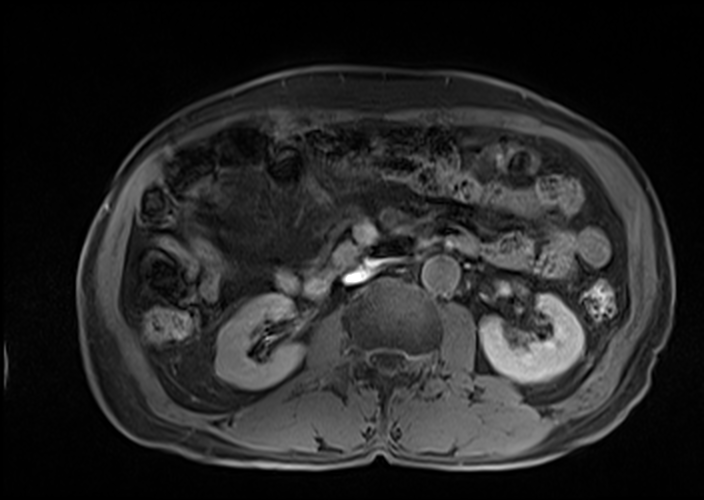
Liver MRI in the hepatobiliary phase after gadoxetic acid, axial image.
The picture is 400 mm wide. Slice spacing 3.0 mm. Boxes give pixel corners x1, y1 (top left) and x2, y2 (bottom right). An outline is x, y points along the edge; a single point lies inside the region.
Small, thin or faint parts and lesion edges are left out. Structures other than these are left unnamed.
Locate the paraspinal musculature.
The right paraspinal musculature occupies x1=230 y1=390 x2=375 y2=451. The left paraspinal musculature lies at x1=390 y1=390 x2=537 y2=455.